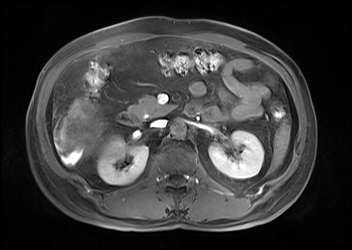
Preoperative liver MRI, hepatobiliary phase (gadoxetate), transverse slice.
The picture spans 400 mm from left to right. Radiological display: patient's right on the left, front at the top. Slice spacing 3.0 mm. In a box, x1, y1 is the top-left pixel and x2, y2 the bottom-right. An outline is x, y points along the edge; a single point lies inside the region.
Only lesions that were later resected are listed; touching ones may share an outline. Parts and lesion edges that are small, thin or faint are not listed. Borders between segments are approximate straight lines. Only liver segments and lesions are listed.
Couinaud segment V lies at outline 82,97 92,98 104,108 107,116 107,124 104,132 99,137 99,142 93,149 85,149 77,163 67,164 62,160 57,150 53,134 61,126 67,107 74,100. The liver lesion occupies outline 78,100 83,103 85,101 94,107 100,126 97,134 86,144 79,161 74,164 67,164 62,160 57,150 53,134 63,125 65,117, located in Couinaud segment V, measuring 75 mm on this slice.